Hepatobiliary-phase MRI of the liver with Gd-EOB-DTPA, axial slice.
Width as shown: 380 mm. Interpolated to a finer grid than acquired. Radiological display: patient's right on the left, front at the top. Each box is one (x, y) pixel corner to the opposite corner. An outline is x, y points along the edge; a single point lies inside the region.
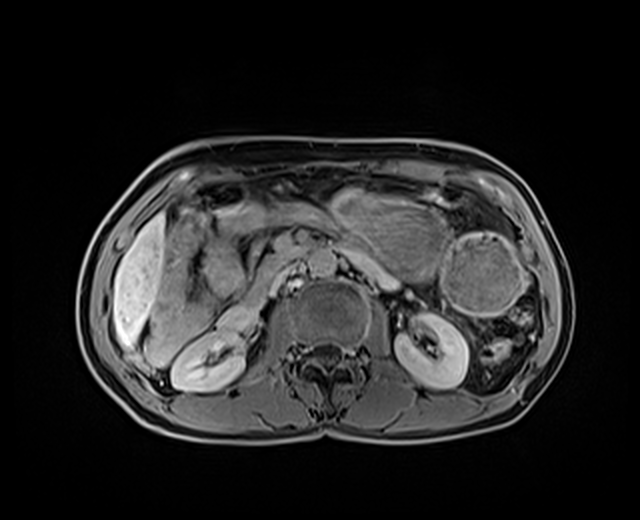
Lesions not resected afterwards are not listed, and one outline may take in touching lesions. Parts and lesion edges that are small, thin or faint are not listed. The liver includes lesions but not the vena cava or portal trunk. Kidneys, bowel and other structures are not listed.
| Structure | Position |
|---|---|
| liver | outline 160,210 165,212 163,271 157,295 151,302 135,347 126,351 118,343 116,335 112,305 114,276 142,228 |
| right back muscle group (paraspinal) | outline 272,376 283,376 288,386 296,380 317,386 321,407 311,414 313,423 307,427 264,425 253,429 210,429 186,423 170,411 170,406 180,396 237,396 248,384 |
| left back muscle group (paraspinal) | outline 372,378 393,380 426,400 436,396 467,396 477,400 481,409 467,419 393,433 386,433 383,427 344,423 344,412 334,403 334,390 338,386 361,384 |